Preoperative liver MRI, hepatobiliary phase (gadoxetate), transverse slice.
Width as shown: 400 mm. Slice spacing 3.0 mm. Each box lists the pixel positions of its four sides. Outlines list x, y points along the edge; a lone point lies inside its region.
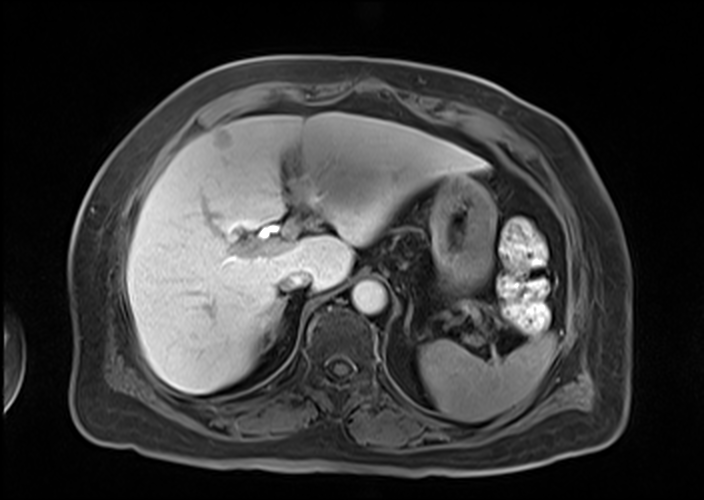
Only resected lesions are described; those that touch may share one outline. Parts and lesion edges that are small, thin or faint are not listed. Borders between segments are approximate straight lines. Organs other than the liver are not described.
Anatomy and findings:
- Segment 1: outline (306, 236) (333, 236) (349, 244) (353, 250) (353, 263) (347, 277) (333, 287) (312, 291) (310, 272) (292, 271) (292, 264) (284, 253) (288, 246)
- Segment 2: outline (320, 112) (357, 114) (419, 128) (485, 160) (489, 169) (438, 175) (408, 193) (363, 245) (352, 245) (338, 233) (338, 226) (308, 193) (308, 176) (304, 171) (306, 126) (308, 118)
- Segment 4: outline (264, 114) (301, 114) (305, 118) (305, 147) (292, 143) (279, 158) (279, 187) (285, 211) (269, 223) (186, 145) (202, 132)
- Segment 7: outline (128, 286) (273, 286) (275, 311) (265, 335) (255, 344) (253, 359) (239, 377) (205, 393) (188, 393) (166, 383) (146, 357) (138, 337) (136, 316) (132, 315)
- Segment 8: outline (184, 146) (193, 150) (267, 222) (242, 231) (239, 239) (244, 244) (265, 244) (287, 256) (291, 273) (279, 283) (128, 285) (128, 252) (140, 208) (152, 184)